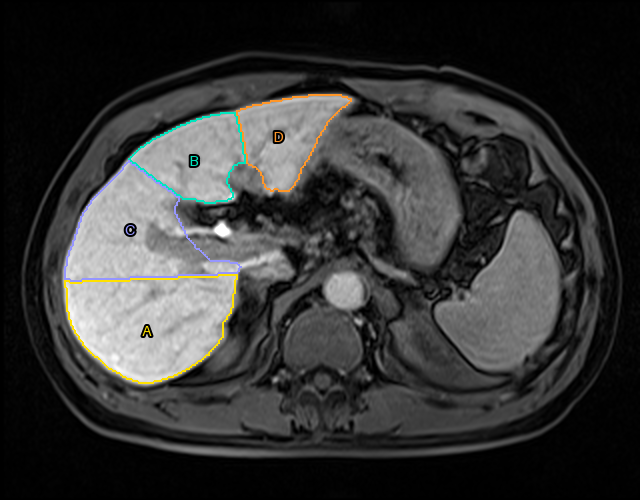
Hepatobiliary-phase MRI of the liver with Gd-EOB-DTPA, transverse slice, with regions outlined and lettered.
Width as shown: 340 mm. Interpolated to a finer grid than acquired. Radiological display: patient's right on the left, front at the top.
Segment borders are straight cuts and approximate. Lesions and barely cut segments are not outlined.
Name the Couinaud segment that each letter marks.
A: Couinaud segment VII
B: Couinaud segment IV
C: Couinaud segment VIII
D: Couinaud segment III